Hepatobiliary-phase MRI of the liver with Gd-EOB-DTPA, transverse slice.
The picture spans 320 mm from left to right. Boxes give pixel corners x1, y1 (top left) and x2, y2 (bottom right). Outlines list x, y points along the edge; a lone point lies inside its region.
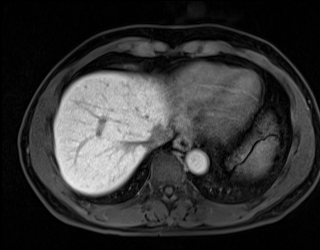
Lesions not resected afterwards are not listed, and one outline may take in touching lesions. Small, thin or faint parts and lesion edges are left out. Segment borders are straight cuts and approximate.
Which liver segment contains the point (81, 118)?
Segment VIII.
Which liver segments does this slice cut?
Segments II, IV, VII and VIII.
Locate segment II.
Outline 155,85 157,85 161,89 164,95 165,104 168,111 168,122 165,126 159,125 157,123.
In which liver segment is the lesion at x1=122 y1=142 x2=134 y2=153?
Segment VII.
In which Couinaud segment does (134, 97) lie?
Segment IV.
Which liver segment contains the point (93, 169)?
Segment VII.
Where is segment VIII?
Outline 73,83 77,83 85,91 99,98 151,134 149,138 145,142 52,143 53,121 60,104 60,99.